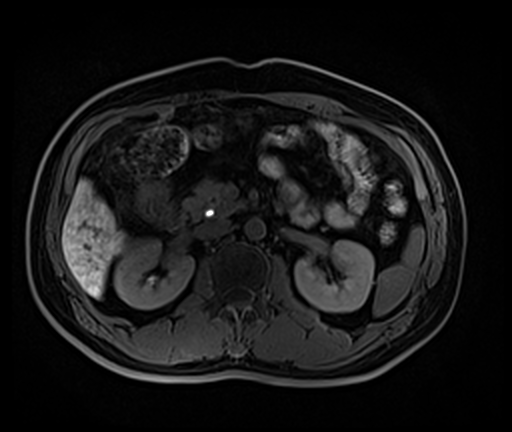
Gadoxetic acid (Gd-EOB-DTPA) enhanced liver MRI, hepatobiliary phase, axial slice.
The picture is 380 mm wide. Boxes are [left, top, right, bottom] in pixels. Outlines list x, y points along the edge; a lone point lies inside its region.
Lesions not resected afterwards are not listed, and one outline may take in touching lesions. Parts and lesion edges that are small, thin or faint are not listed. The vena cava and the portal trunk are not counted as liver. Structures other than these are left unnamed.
{"liver": "[62, 180, 121, 297]", "spleen": "outline 418,228 423,230 423,255 419,267 415,270 415,279 389,311 376,313 374,304 380,276 386,270 404,263 404,252 412,234", "right paraspinal muscle group (erector spinae)": "[132, 312, 229, 359]", "left paraspinal muscle group (erector spinae)": "[246, 314, 351, 363]"}